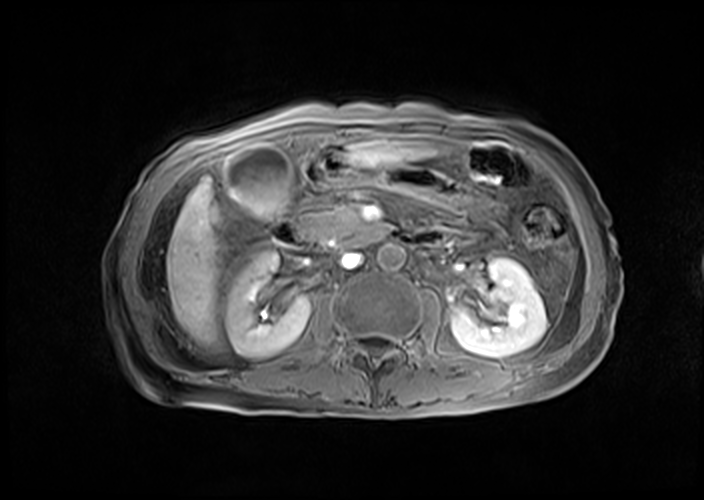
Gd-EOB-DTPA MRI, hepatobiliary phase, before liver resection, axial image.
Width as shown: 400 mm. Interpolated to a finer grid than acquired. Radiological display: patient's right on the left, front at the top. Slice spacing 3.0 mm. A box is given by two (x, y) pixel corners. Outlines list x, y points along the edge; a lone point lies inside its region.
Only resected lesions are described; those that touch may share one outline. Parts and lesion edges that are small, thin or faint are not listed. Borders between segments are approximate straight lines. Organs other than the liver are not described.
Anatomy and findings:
- Segment 3: (373, 153)
- Segment 5: outline (204, 176) (211, 176) (213, 193) (221, 208) (219, 291) (172, 305) (166, 281) (168, 246) (186, 198)
- Segment 6: outline (214, 294) (217, 294) (217, 327) (221, 338) (219, 351) (206, 349) (192, 339) (172, 311) (172, 306)